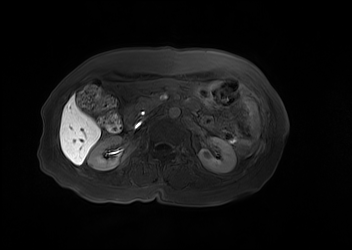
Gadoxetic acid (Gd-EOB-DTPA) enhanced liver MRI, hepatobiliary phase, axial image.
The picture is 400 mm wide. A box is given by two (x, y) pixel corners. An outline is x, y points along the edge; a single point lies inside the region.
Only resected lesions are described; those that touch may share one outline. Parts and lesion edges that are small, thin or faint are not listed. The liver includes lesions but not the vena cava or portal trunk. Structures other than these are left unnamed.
Located structures:
- Liver: (60, 94)-(100, 164)
- Right back muscle group (paraspinal): (136, 175)
- Left back muscle group (paraspinal): (200, 181)
No lesion that was later resected is cut by this slice.